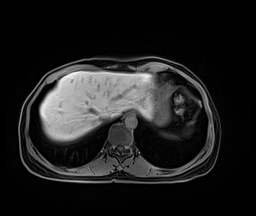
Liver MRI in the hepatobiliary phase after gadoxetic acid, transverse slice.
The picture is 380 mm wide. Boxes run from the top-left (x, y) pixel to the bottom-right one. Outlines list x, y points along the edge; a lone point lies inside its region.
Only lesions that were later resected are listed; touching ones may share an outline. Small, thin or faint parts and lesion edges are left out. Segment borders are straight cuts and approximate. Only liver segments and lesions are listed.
On this slice:
- Segment 1: outline 107,112 117,112 118,113 119,113 119,114 118,114 116,116 114,116 113,117 105,116 104,115 105,114 105,113 106,113
- Segment 2: outline 102,72 126,74 141,73 150,75 154,86 152,90 153,107 151,118 145,117 139,110 133,107 125,109 120,112 109,111
- Segment 4: outline 78,71 101,72 108,111 105,112 103,115 97,112 87,103 58,83 60,79 66,75
- Segment 7: outline 97,121 98,121 97,125 89,129 83,134 72,139 67,139 66,140 54,139 50,137 46,132 46,131 66,130 74,127 81,126 85,124 93,123
- Segment 8: outline 58,84 101,115 98,120 66,129 45,130 40,114 40,107 46,96 53,90